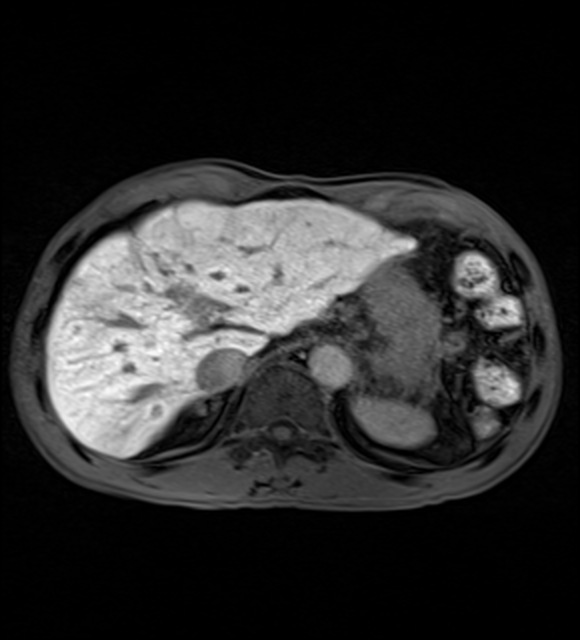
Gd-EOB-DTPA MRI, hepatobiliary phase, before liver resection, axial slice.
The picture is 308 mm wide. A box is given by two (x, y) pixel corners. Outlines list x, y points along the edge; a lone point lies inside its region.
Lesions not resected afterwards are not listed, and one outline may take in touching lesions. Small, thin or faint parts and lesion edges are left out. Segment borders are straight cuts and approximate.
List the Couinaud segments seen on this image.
Segments I, II, IV, VII and VIII.
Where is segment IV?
Outline (152, 216) (205, 300) (201, 304) (199, 339) (64, 293) (70, 276) (92, 248) (116, 234) (133, 236).
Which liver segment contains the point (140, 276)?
Segment IV.
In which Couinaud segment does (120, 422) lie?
Segment VII.
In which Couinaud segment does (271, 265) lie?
Segment II.
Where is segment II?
Outline (266, 200) (319, 200) (341, 206) (413, 240) (415, 245) (378, 263) (363, 283) (336, 295) (321, 315) (304, 319) (287, 333) (262, 333) (232, 325) (222, 317) (219, 301) (204, 299) (154, 216) (188, 202) (235, 208).